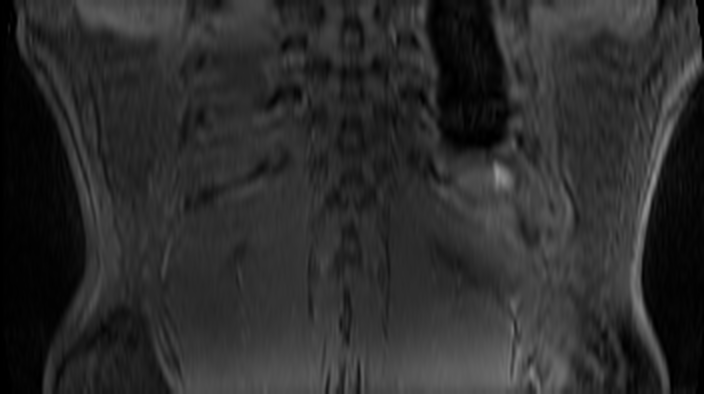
Hepatobiliary-phase MRI of the liver with Gd-EOB-DTPA, coronal reformatted image.
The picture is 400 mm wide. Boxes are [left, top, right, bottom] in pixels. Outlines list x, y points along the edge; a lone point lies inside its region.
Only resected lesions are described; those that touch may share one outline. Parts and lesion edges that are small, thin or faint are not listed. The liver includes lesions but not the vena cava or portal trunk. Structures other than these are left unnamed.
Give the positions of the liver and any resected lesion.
The liver is seen at (503, 177).
No resected lesion lies on this slice.